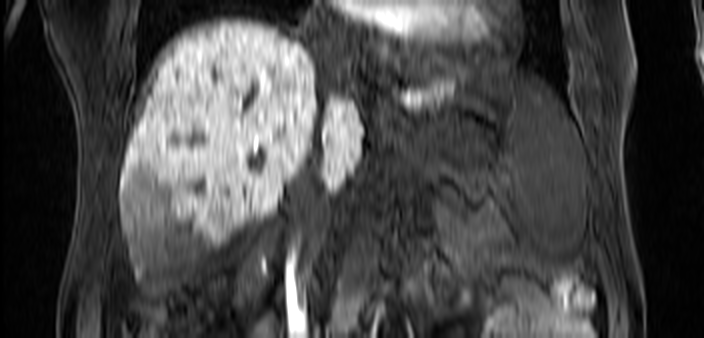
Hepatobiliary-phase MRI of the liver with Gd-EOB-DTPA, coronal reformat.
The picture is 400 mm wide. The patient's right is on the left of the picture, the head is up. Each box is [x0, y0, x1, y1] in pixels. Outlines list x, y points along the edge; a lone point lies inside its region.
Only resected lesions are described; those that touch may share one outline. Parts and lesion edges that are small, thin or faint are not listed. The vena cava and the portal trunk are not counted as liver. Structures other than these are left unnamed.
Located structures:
- Liver: outline 211,26 268,26 293,48 305,48 315,64 317,96 309,146 318,151 326,101 346,95 363,122 361,162 326,194 316,153 305,152 307,162 297,163 281,186 274,216 221,242 183,276 183,289 145,300 120,215 126,143 164,59 and outline 427,79 464,79 465,83 455,91 456,99 445,99 442,105 396,104 396,101 402,98 400,91 404,90 406,85 424,85
- Spleen: outline 521,90 534,90 547,100 556,100 555,109 573,128 581,149 577,157 587,188 581,196 581,230 573,252 544,252 520,215 512,122 520,101 526,98
- Focal liver lesion: outline 135,169 156,169 157,172 156,173 151,173 149,175 149,178 151,180 159,180 159,183 158,184 153,184 150,189 139,189 138,186 140,183 140,180 132,178 132,175 and outline 175,248 193,249 189,254 193,267 175,270 171,278 179,283 166,295 145,295 146,281 158,278 156,265 170,259; 38 mm across on this slice (largest piece)